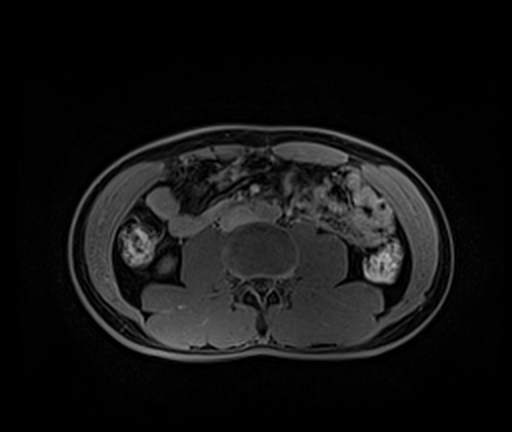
Gd-EOB-DTPA MRI, hepatobiliary phase, before liver resection, transverse slice.
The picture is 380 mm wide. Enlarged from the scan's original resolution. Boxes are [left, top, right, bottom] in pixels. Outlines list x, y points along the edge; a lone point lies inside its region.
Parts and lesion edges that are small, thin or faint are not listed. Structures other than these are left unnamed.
{"right back muscle group (paraspinal)": "[146, 298, 259, 349]", "left back muscle group (paraspinal)": "[270, 294, 375, 345]"}